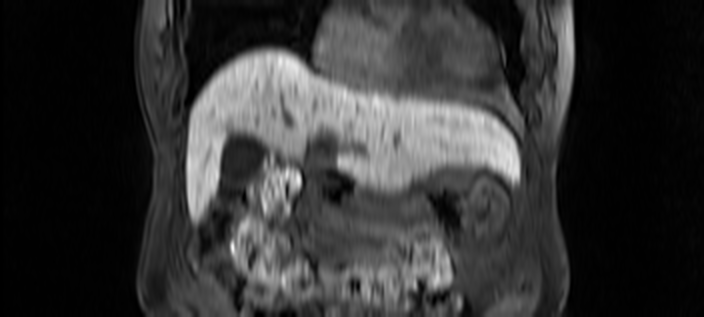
Hepatobiliary-phase MRI of the liver with Gd-EOB-DTPA, coronal reformat.
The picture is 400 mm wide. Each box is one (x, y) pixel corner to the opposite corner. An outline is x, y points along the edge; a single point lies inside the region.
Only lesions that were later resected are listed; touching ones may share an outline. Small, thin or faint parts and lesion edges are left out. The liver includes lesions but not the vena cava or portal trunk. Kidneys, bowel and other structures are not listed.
The liver lies at outline 258,48 285,48 319,79 353,90 490,111 521,159 517,183 492,168 439,163 392,194 338,172 339,153 368,146 342,131 315,131 305,157 271,152 256,136 229,136 217,194 201,202 195,221 186,194 194,101 225,63.